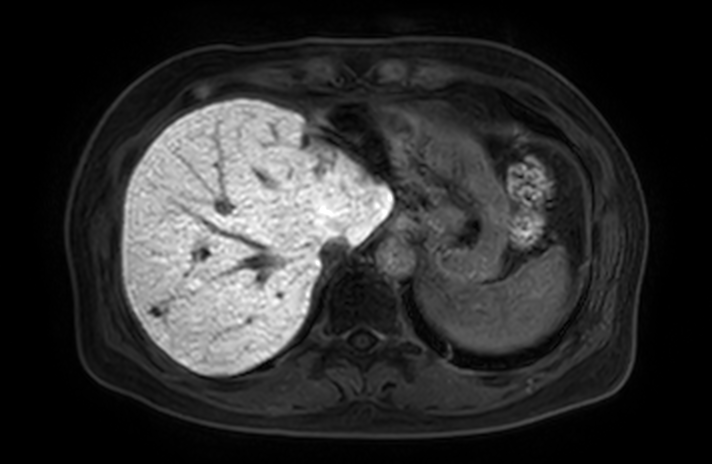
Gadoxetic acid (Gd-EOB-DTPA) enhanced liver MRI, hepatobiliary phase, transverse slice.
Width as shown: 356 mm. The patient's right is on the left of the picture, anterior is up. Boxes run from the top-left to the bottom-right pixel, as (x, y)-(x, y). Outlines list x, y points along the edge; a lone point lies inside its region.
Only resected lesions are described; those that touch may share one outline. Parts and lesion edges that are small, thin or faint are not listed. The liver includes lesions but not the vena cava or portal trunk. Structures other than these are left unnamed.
The liver occupies (122, 98)-(391, 373). The spleen is seen at (422, 246)-(567, 347).
No resected lesion lies on this slice.